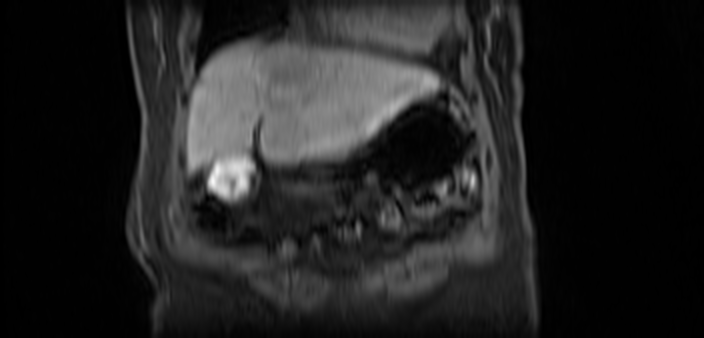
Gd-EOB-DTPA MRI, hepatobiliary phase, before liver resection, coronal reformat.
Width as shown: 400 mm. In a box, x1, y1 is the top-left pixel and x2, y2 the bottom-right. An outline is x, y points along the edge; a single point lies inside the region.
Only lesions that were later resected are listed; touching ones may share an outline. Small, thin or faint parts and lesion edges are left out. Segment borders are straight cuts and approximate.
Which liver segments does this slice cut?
Segments II, III and IV.
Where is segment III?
Outline 283,105 407,106 407,109 397,110 393,120 377,131 370,142 362,142 351,157 327,157 324,163 289,163 286,168 269,168 258,151 260,127 273,121.
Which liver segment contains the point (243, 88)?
Segment IV.
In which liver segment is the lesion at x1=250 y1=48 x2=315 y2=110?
Segment IV with extension into segment II.
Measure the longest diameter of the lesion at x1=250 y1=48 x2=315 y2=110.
About 39 mm.
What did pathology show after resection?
Hepatocellular carcinoma.